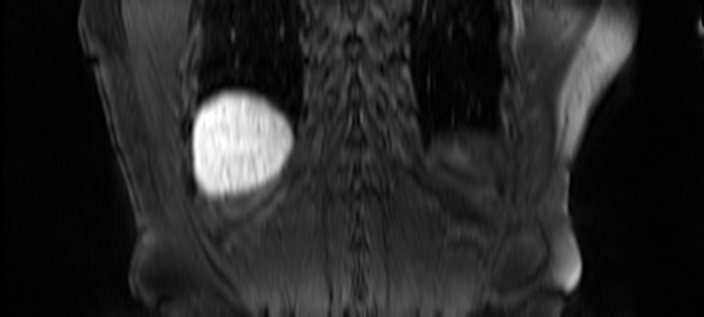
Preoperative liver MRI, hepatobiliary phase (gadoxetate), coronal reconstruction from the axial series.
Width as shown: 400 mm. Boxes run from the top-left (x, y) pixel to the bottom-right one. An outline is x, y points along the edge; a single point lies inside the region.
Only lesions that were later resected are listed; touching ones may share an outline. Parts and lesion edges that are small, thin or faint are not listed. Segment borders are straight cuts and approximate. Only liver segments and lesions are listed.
Segment VI: outline 195,126 288,126 293,141 281,172 274,179 253,184 250,189 206,194 194,178. Segment VII: outline 219,95 246,95 248,100 262,100 263,104 268,106 271,111 278,111 281,120 287,122 287,125 197,126 196,122 200,112 210,104 211,100 217,100.